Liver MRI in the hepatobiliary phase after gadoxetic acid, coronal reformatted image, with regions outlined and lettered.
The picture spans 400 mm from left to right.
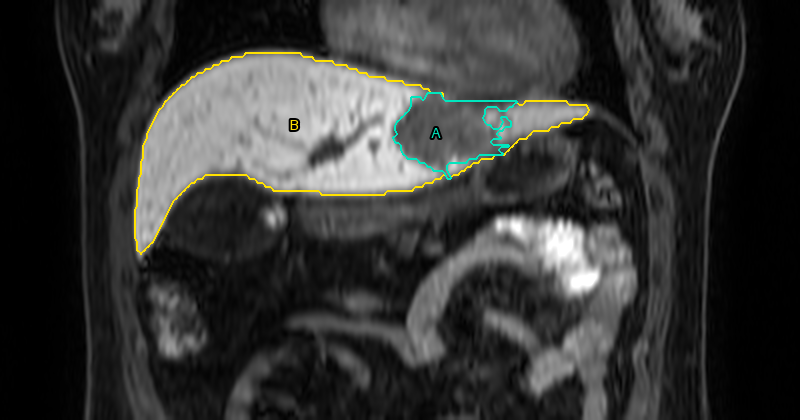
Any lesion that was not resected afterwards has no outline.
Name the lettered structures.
A: liver lesion (later resected)
B: liver